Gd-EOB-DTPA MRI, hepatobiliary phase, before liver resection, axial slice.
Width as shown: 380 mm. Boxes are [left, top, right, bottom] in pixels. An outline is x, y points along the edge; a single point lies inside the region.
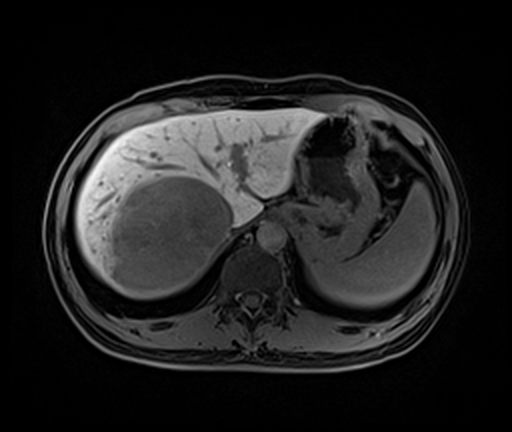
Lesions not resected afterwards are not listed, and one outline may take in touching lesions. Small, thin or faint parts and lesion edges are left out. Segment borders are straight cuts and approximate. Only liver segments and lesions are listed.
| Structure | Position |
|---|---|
| segment 1 | (245, 206) |
| segment 2 | (269, 138) |
| segment 4 | (216, 135) |
| segment 7 | (144, 251) |
| segment 8 | (154, 165) |
| lesion | [108, 178, 231, 295]; in segment 7 with extension into segment 8; measuring 103 mm on this slice; darker than the surrounding parenchyma |